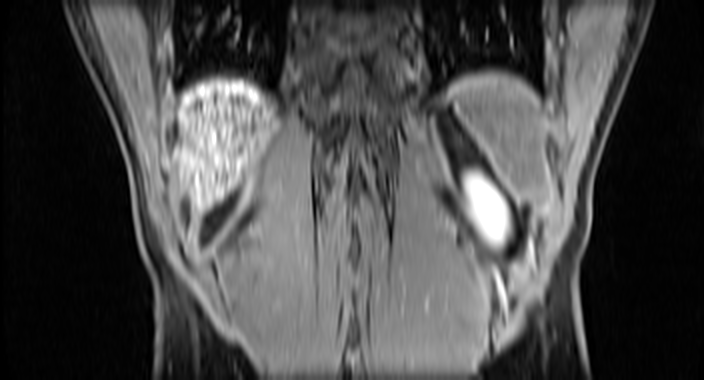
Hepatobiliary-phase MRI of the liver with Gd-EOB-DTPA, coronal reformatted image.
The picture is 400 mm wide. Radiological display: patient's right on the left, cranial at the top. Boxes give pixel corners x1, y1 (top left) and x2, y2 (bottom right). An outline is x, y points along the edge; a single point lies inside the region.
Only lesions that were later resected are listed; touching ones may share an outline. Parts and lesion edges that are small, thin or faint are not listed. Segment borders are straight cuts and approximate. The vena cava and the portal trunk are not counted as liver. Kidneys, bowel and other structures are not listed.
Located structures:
- Liver: x1=178 y1=79 x2=273 y2=200
- Spleen: x1=460 y1=74 x2=547 y2=194
This slice passes through no resected lesion.